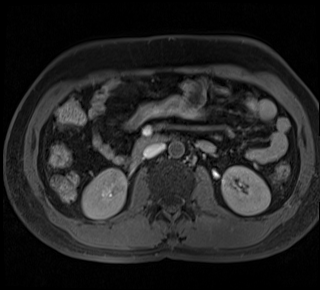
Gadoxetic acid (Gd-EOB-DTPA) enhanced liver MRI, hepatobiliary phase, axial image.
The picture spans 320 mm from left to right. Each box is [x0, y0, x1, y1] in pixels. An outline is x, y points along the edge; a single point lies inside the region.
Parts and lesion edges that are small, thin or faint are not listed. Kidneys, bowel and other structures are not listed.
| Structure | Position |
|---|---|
| right paraspinal musculature | outline 127,217 143,217 147,219 147,222 151,226 155,220 161,221 169,228 169,233 161,240 161,242 154,246 125,247 91,243 80,237 73,230 73,227 76,225 104,226 |
| left paraspinal musculature | outline 204,214 226,223 238,225 263,222 268,225 268,231 261,239 241,247 195,247 182,243 181,242 186,238 178,234 177,225 183,219 190,220 194,223 198,217 |